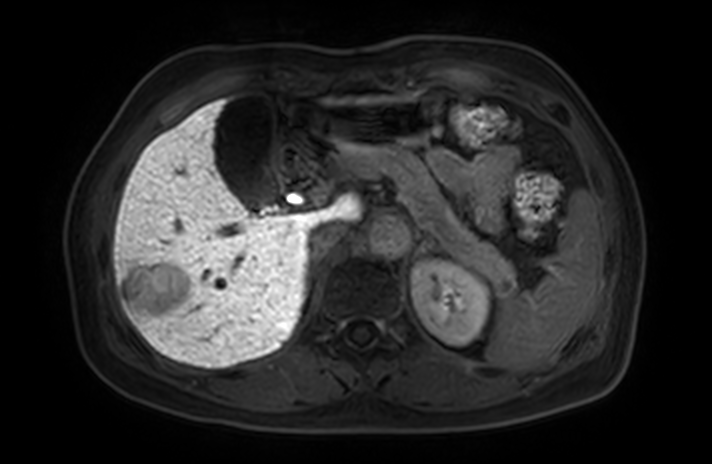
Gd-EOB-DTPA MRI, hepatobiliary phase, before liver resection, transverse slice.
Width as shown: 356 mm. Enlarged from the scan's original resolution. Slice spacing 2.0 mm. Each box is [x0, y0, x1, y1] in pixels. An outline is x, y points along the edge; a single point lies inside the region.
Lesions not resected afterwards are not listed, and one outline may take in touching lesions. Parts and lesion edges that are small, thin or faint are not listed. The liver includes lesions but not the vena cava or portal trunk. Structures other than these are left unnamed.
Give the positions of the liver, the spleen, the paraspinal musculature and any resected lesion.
Liver: outline 208,104 219,104 213,122 215,167 248,214 256,218 315,218 342,196 351,196 359,204 357,217 316,219 305,232 303,293 289,335 263,355 223,367 174,359 142,335 122,297 114,243 120,202 142,152 158,136. The spleen lies at outline 578,194 589,196 597,218 597,269 589,305 571,335 535,363 496,365 488,357 496,312 506,300 535,294 554,275 562,222. The right paraspinal musculature is seen at [208, 350, 357, 403]. Left paraspinal musculature: (418, 379). The focal liver lesion lies at [122, 264, 189, 315], 35 mm across on this slice, hypointense to the surrounding liver.